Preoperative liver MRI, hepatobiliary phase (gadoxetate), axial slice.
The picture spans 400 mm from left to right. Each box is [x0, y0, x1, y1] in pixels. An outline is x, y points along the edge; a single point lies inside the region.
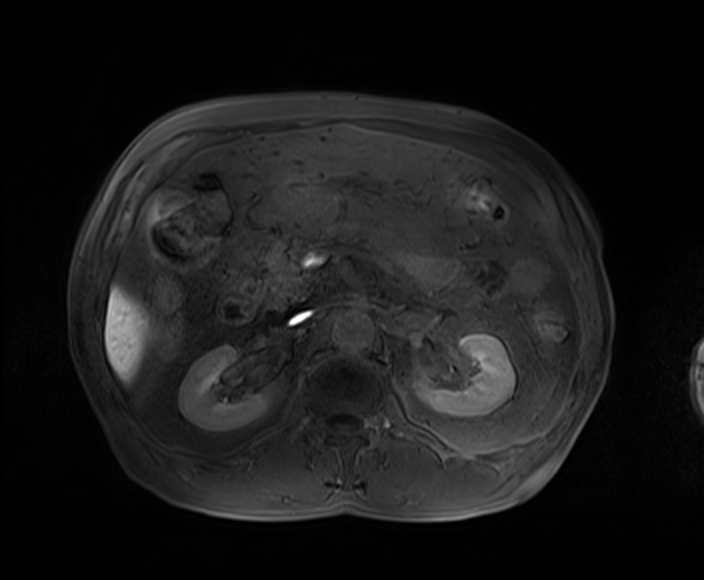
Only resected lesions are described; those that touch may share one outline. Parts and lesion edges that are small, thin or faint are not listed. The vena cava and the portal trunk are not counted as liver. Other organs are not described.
The liver lies at outline 112,288 129,296 145,318 141,359 129,379 114,369 106,351 108,298. The right paraspinal muscle group is seen at outline 288,446 303,450 308,470 316,467 318,456 326,452 335,456 339,473 335,483 325,486 329,493 323,499 313,503 287,497 281,501 232,501 198,487 200,474 249,474 262,458. Left paraspinal muscle group: outline 390,440 423,444 444,466 452,460 489,466 501,481 485,495 455,505 411,499 372,503 358,462 373,452 387,468 384,448.
This slice passes through no resected lesion.